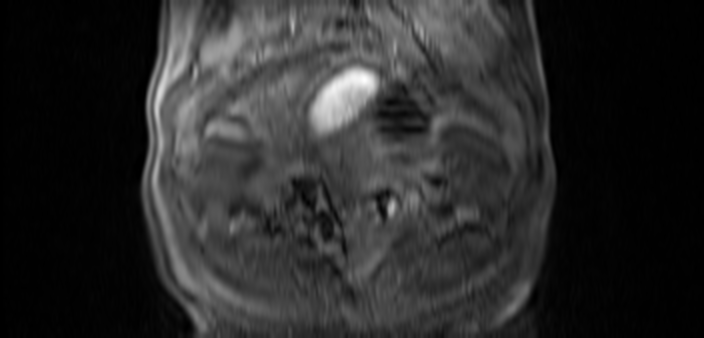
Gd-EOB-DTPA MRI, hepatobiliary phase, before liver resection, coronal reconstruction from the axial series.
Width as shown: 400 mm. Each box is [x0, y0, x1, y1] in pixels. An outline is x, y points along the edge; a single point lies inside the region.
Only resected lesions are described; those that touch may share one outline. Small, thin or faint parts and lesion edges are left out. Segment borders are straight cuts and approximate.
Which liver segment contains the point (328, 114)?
Segment 3.
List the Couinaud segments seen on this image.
Segments 2 and 3.